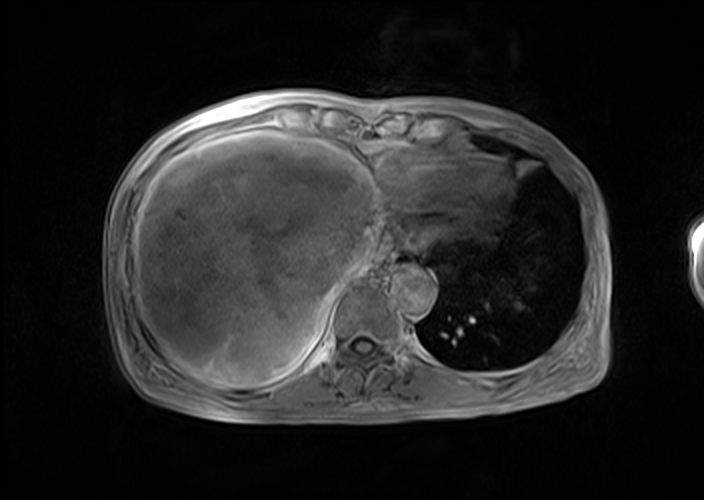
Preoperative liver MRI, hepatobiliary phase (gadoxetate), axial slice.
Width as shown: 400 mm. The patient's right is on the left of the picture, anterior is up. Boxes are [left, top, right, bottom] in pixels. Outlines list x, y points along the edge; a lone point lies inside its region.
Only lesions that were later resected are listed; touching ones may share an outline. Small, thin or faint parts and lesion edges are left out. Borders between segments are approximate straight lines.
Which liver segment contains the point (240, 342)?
Segment VII.
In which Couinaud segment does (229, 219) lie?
Segment VIII.
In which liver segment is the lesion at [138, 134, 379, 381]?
Segment VIII, extending into segments VII and IV.
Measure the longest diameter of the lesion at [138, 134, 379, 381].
About 150 mm.
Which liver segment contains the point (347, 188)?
Segment IV.
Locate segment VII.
Outline 330,286 339,287 331,296 317,335 301,357 279,375 247,385 222,383 190,369 170,353 144,313.
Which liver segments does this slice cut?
Segments IV, VII and VIII.